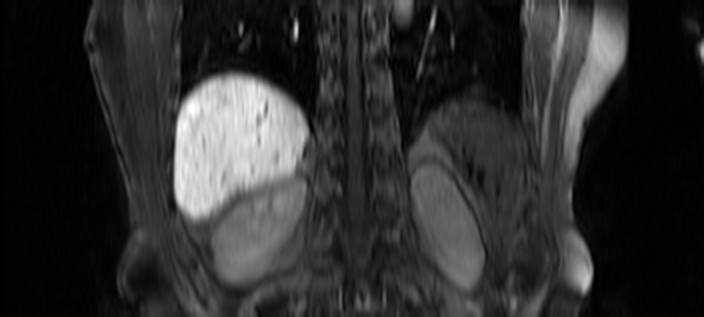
Gadoxetic acid (Gd-EOB-DTPA) enhanced liver MRI, hepatobiliary phase, coronal reconstruction from the axial series.
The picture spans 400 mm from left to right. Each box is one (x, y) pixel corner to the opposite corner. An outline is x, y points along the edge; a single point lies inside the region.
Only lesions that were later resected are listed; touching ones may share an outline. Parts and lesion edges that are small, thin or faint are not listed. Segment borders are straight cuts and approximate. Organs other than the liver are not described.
On this slice:
- Segment VI: outline 305,126 307,135 303,138 290,179 239,184 216,210 207,210 204,216 184,215 174,194 178,127
- Segment VII: outline 223,74 246,74 249,79 260,79 263,85 271,85 297,107 305,125 178,126 184,101 192,91 198,90 207,79 220,79
No resected lesion lies on this slice.